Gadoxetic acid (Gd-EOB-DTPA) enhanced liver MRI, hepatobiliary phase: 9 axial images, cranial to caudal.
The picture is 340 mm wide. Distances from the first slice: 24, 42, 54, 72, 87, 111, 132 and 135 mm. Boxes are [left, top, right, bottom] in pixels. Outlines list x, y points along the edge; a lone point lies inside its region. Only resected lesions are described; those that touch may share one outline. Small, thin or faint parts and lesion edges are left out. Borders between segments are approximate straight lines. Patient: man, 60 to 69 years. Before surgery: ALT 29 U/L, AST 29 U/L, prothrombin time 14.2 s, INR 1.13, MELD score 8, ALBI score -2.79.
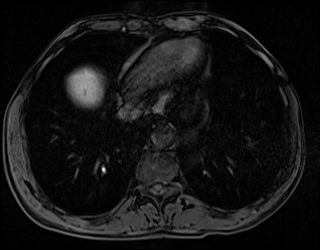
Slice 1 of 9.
Shows segments IV and VIII.
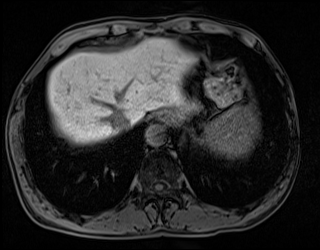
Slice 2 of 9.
Shows segments I, II, IV, VII and VIII.
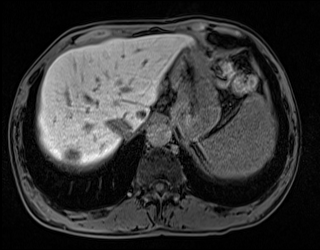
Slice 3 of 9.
Shows segments I, II, IV, VII and VIII. Lesion 1 at [62, 148, 81, 167], lying in segment VII, 22 mm across on this slice, hypointense relative to the liver.
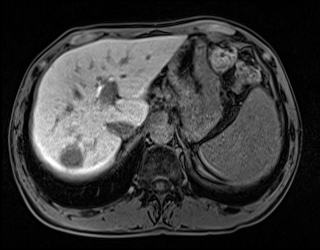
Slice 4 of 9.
Shows segments I, II, IV, VII and VIII. Lesion 1 at [59, 141, 86, 170], located in segment VII, 34 mm across on this slice, hypointense to the surrounding liver.
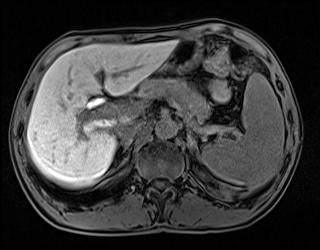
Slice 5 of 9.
Shows segments III, IV, V and VI.
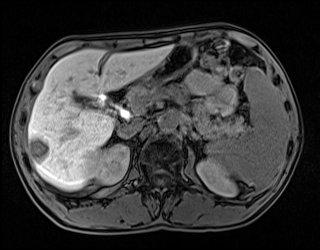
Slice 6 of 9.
Shows segments III, IV, V and VI. Lesion 2 at [29, 134, 49, 164], lying in segment VI, measuring 33 mm on this slice, hypointense to the surrounding liver.
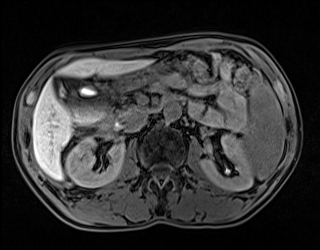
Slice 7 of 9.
Shows segments III, IV, V and VI.
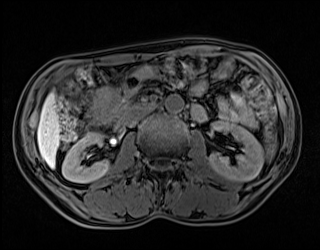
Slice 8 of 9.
Shows the liver.
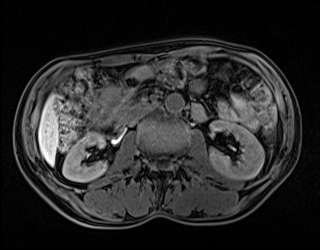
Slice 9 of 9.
Shows the liver.
Overall: lesion 1 in segment VII, up to 34 mm across; lesion 2 in segment VI, up to 34 mm across; later resected. Pathology result on record: hepatocellular carcinoma. Non-tumoral liver on pathology: fibrosis or cirrhosis.
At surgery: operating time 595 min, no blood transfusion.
No post-hepatectomy liver failure of grade B or C was recorded.